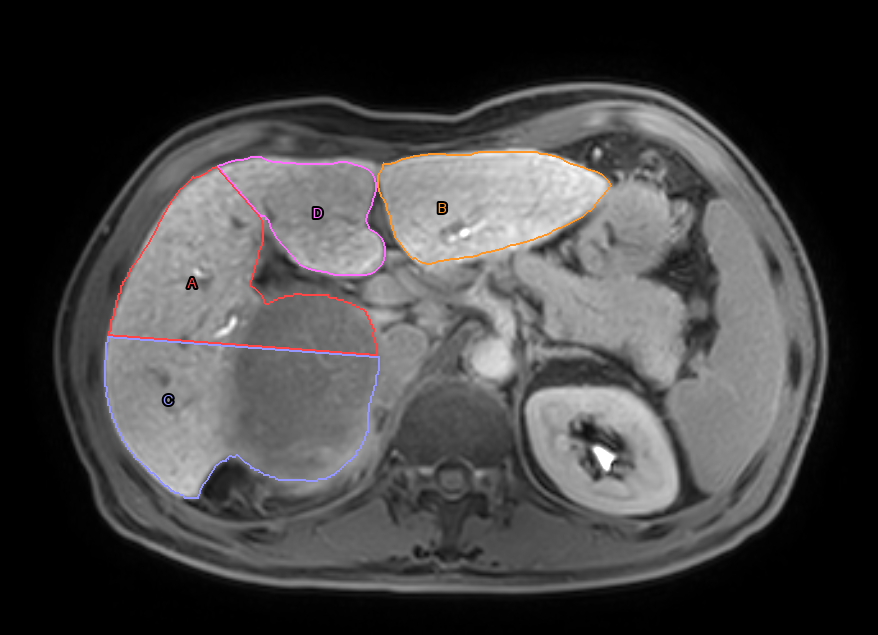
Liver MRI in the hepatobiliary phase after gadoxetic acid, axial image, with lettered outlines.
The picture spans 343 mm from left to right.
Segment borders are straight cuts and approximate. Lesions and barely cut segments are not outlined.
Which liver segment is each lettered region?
A: segment V (right anterior section, inferior)
B: segment III (left lateral section, inferior)
C: segment VI (right posterior section, inferior)
D: segment IV (left medial section)